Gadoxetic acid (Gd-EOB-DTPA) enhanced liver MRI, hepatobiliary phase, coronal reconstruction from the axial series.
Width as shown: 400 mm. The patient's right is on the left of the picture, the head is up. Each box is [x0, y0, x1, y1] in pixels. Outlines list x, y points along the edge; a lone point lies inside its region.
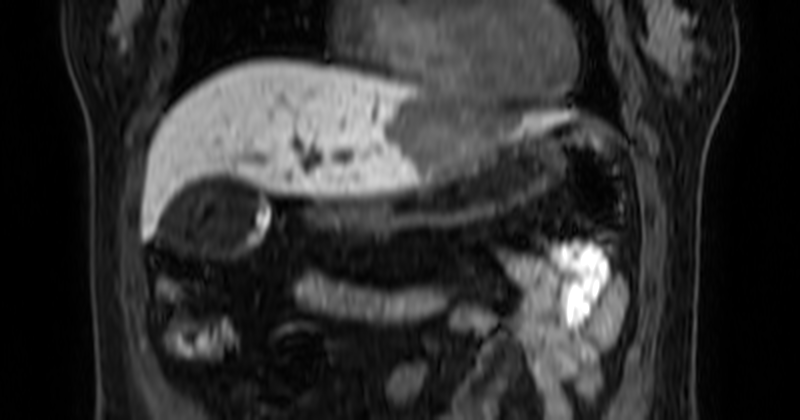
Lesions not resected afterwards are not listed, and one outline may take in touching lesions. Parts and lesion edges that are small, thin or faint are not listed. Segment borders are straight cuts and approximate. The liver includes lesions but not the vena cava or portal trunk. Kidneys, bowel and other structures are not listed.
Liver: outline 257,60 340,68 377,80 418,84 423,92 453,100 484,100 497,108 507,104 520,111 560,108 575,118 521,139 506,155 473,163 446,183 421,183 380,195 289,195 236,175 187,179 145,239 144,185 160,125 195,88 229,68. The lesion occupies [386, 92, 521, 183], in segment II, extending into segment III, measuring 69 mm on this slice, darker than the surrounding parenchyma.